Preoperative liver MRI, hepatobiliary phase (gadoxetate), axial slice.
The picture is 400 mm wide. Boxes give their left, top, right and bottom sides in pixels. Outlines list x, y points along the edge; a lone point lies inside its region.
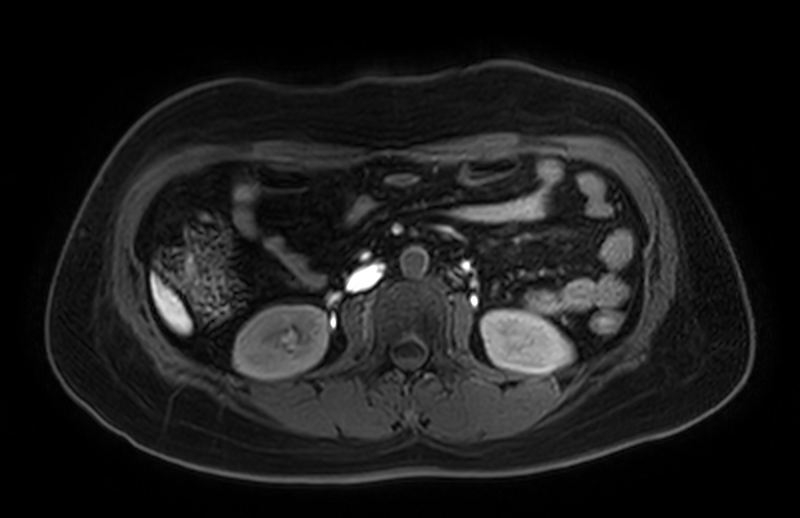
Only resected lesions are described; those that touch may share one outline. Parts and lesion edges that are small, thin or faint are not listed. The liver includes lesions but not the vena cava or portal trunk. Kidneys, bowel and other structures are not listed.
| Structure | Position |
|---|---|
| liver | outline (154, 280) (159, 282) (164, 288) (167, 288) (179, 300) (181, 307) (185, 310) (189, 318) (189, 329) (187, 331) (176, 329) (160, 311) (154, 299) (154, 292) (152, 291) (152, 282) |
| right paraspinal muscle group | outline (352, 380) (363, 382) (370, 406) (372, 390) (379, 392) (384, 382) (395, 386) (399, 415) (385, 437) (362, 439) (355, 433) (316, 437) (274, 417) (250, 395) (256, 388) (300, 384) (313, 386) (319, 394) (322, 384) |
| left paraspinal muscle group | outline (466, 376) (495, 382) (500, 390) (549, 380) (559, 388) (559, 399) (543, 412) (543, 417) (513, 433) (446, 437) (422, 427) (420, 414) (410, 399) (410, 388) (416, 382) (433, 380) (443, 382) (449, 392) |
No resected lesion lies on this slice.